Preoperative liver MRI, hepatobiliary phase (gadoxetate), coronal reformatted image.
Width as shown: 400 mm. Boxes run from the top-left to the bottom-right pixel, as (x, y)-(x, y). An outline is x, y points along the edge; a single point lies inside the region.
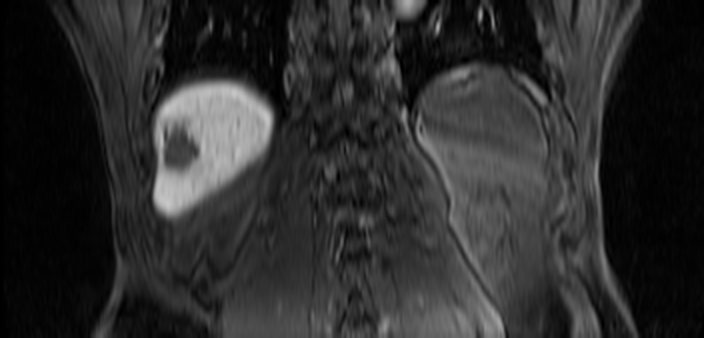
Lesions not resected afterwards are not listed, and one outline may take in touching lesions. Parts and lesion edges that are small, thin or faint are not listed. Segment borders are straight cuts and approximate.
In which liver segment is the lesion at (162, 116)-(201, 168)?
Segment 6.
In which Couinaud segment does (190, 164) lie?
Segment 6.
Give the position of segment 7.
(154, 79)-(273, 131).
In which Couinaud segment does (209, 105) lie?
Segment 7.
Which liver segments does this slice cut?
Segments 6 and 7.